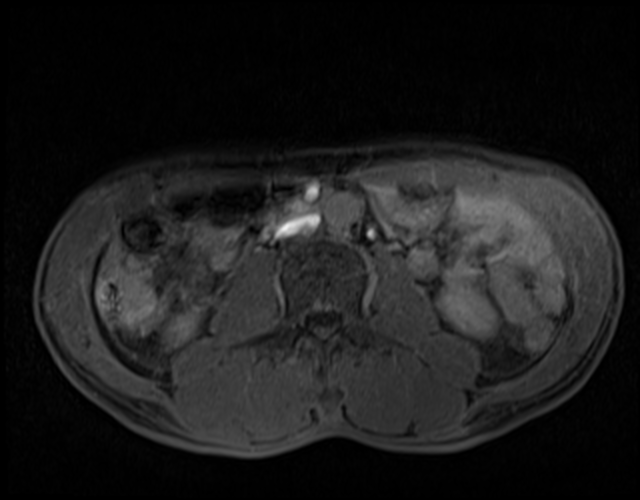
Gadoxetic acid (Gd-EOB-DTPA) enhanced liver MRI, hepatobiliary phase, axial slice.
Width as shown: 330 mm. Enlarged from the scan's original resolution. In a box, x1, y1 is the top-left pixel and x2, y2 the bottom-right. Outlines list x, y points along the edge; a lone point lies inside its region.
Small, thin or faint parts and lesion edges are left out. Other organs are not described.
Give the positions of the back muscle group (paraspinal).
Right back muscle group (paraspinal): (245, 397). Left back muscle group (paraspinal): (386, 395).